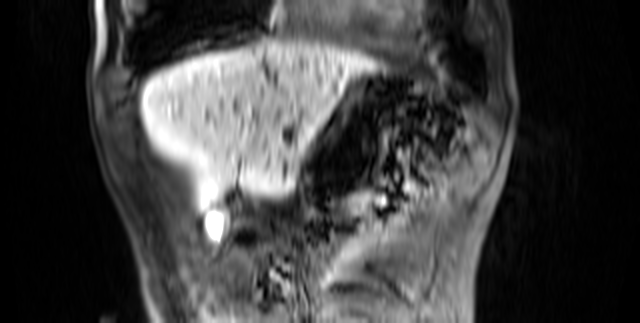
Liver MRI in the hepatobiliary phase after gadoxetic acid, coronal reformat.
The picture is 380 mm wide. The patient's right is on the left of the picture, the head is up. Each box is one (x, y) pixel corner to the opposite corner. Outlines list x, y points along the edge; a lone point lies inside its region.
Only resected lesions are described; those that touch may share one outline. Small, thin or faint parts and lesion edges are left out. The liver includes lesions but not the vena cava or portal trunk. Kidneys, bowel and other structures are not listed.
The liver occupies (142, 40) to (379, 196).